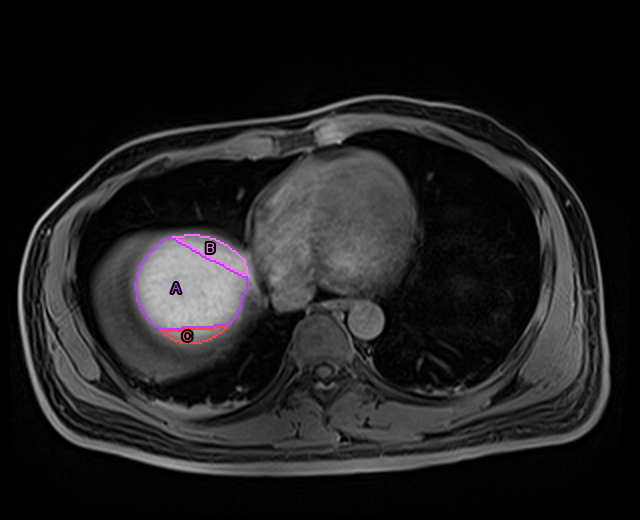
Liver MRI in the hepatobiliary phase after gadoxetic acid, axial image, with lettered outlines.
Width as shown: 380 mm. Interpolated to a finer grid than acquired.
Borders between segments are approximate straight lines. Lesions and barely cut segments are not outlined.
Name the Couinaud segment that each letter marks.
A: segment 8
B: segment 4
C: segment 7